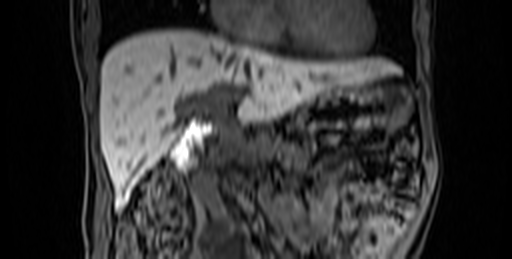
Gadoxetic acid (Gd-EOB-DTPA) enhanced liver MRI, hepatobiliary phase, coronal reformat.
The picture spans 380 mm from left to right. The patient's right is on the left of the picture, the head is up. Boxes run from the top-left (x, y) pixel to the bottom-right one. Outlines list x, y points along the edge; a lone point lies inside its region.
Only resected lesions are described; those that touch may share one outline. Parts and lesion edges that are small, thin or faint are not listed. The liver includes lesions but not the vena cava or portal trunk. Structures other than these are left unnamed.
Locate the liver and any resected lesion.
Liver: outline 155,28 202,28 229,45 257,49 283,61 385,57 401,71 362,84 327,88 271,120 240,120 238,110 248,90 236,84 217,84 177,100 173,106 177,136 167,152 139,175 127,201 116,205 116,187 100,140 102,65 106,53 121,40.
No resected lesion lies on this slice.